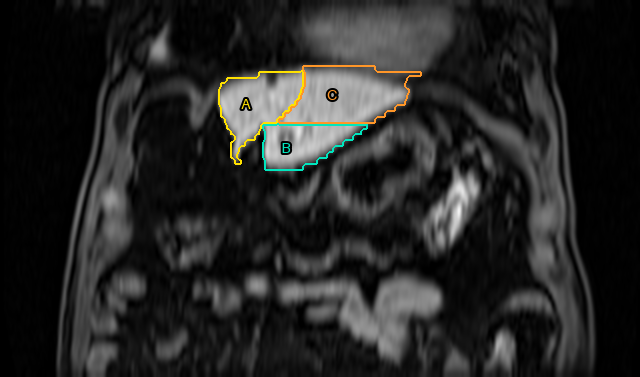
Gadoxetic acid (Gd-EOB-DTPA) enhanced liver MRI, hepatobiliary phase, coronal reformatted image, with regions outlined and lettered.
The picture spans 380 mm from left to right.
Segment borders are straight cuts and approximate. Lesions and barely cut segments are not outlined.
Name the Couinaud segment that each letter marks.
A: segment 4
B: segment 3
C: segment 2